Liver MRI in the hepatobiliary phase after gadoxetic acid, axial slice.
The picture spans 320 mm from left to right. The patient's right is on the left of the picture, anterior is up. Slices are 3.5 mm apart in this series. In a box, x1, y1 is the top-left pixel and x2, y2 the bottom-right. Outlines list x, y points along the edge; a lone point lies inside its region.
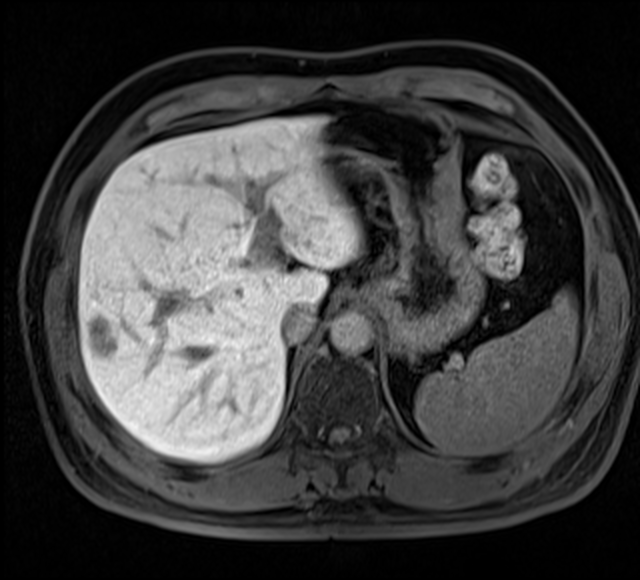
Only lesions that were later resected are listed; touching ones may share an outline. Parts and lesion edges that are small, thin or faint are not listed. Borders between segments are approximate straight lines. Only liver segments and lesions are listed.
S1 occupies outline 302,266 323,270 327,276 327,289 317,303 298,303 282,309 268,293 266,278 274,270 295,270. S2 lies at outline 304,116 323,120 317,136 321,148 319,165 357,232 353,255 329,269 304,265 284,247 280,218 266,203 266,190 254,175 238,129 242,124 268,118. S4 is seen at outline 234,126 239,130 257,180 250,181 245,188 245,207 253,218 247,259 277,268 267,274 265,289 285,310 283,317 106,187 108,178 122,162 148,146. S7 occupies outline 274,336 281,338 285,352 283,395 275,423 261,441 215,461 170,455 150,447 118,421 92,383 98,378. S8 is seen at outline 104,186 279,316 279,335 90,379 78,313 80,254 88,220. The lesion lies at outline 98,312 119,326 119,349 111,361 94,359 86,345 86,322, located in S8, measuring 26 mm on this slice, darker than the surrounding parenchyma.